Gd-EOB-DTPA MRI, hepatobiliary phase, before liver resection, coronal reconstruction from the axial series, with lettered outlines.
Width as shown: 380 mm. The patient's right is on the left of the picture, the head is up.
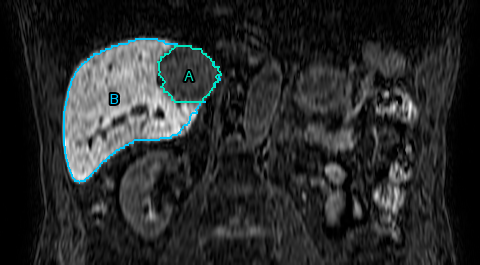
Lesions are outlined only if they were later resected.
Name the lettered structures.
A: hepatic lesion (later resected)
B: liver